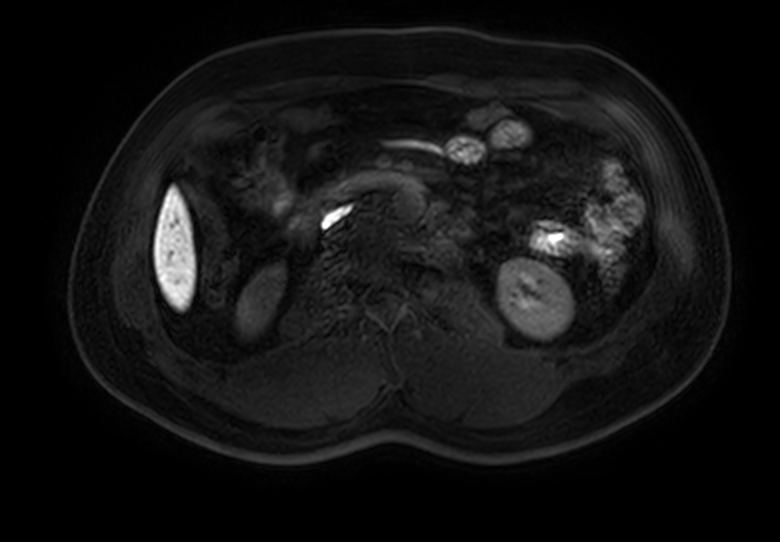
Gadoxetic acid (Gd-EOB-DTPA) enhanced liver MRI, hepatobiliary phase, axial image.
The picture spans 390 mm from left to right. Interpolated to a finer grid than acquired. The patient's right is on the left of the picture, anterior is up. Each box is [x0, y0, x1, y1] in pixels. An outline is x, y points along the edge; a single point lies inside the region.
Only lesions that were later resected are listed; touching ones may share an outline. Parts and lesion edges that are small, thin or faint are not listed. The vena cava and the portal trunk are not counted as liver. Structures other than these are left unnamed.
The liver lies at outline 170,184 179,188 189,208 197,262 197,287 185,311 170,307 162,297 154,271 154,232 160,202. The right paraspinal musculature is seen at outline 372,330 387,356 387,377 373,399 355,413 311,427 258,425 224,393 224,380 242,368 273,362 330,336 363,336. The left paraspinal musculature occupies outline 406,320 413,320 420,332 430,322 439,322 444,332 489,344 514,356 555,364 559,387 541,411 523,423 470,427 463,419 446,417 430,409 410,387 408,368 398,355 398,332.
No resected lesion lies on this slice.